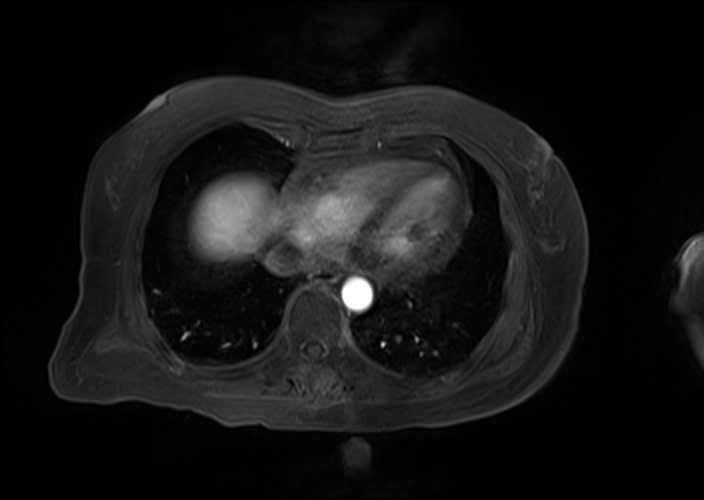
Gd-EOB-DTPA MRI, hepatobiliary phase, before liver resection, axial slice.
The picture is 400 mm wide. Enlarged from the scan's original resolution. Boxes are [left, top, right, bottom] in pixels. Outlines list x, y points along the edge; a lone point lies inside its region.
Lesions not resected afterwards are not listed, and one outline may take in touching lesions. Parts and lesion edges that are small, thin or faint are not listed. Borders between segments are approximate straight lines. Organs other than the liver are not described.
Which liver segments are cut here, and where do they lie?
Segment IV lies at outline 236,182 259,184 267,192 273,204 275,219 271,227 261,237 221,203 218,203 211,195 208,195 208,192 216,188 235,184. Segment VIII is seen at outline 206,194 259,236 259,243 249,253 240,253 233,259 210,259 194,247 190,239 190,220.
No lesion that was later resected is cut by this slice.